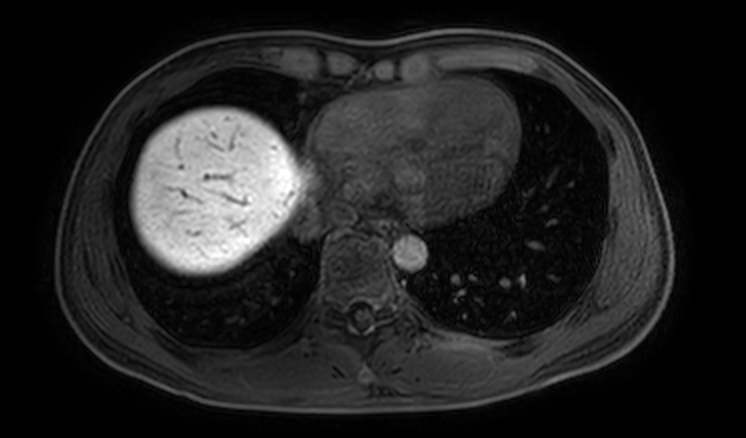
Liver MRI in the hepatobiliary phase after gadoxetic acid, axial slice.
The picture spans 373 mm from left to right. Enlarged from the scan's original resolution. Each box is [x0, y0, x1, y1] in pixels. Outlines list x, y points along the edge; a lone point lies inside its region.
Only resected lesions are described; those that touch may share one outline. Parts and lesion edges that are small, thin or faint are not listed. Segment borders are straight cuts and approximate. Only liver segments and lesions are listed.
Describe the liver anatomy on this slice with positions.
Couinaud segment IV is seen at outline 190,110 245,110 283,134 289,153 301,166 305,178 303,201 196,139 173,121 166,121 185,116. Couinaud segment VII: outline 248,252 255,253 234,263 217,275 182,275 170,271 193,266 200,262 217,262. Couinaud segment VIII: outline 164,122 173,122 196,140 301,200 303,209 297,219 265,249 170,269 146,249 130,207 132,170 150,134.
This slice passes through no resected lesion.